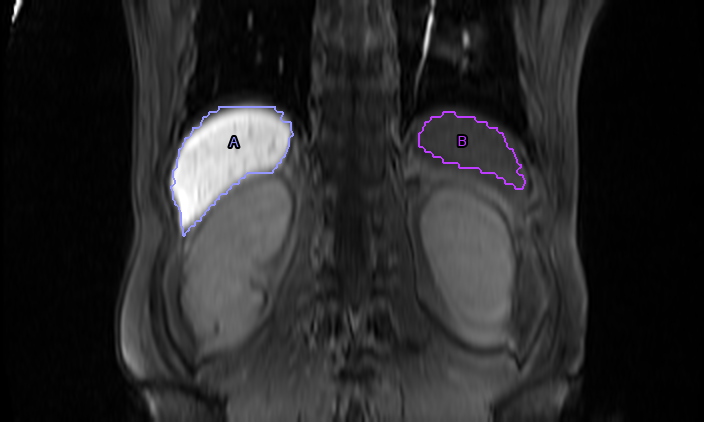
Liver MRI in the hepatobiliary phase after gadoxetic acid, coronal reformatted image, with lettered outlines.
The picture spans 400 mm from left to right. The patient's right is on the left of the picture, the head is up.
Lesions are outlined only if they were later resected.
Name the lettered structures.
A: liver
B: spleen